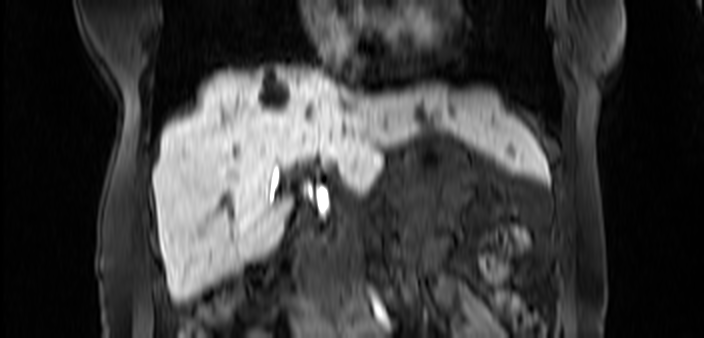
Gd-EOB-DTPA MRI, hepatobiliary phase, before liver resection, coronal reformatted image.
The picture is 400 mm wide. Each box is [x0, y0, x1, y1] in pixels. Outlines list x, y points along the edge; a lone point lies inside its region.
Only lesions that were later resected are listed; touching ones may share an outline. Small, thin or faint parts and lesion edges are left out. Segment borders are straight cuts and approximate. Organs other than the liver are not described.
Couinaud segment I is seen at (359, 165). Couinaud segment II lies at (476, 116). Couinaud segment III is seen at (527, 159). Couinaud segment IV lies at (330, 124). Couinaud segment V lies at (231, 222). Couinaud segment VI: (171, 199). Couinaud segment VII lies at (175, 158). Couinaud segment VIII is seen at (251, 124).
This slice passes through no resected lesion.